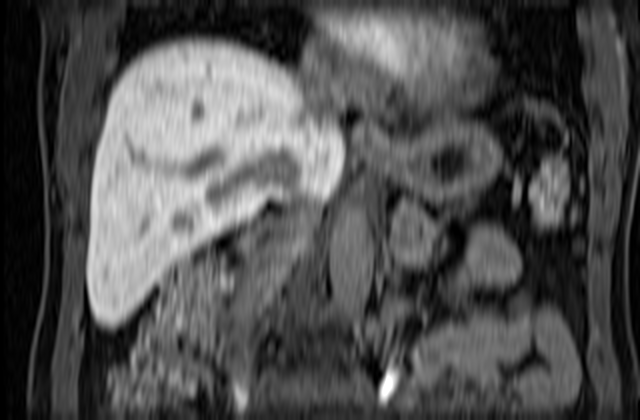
Liver MRI in the hepatobiliary phase after gadoxetic acid, coronal reformatted image.
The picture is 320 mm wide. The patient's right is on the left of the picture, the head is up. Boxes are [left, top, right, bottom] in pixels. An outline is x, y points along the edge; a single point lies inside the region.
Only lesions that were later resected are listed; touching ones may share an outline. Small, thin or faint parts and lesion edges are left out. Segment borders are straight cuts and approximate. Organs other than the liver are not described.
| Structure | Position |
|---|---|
| segment I | outline 313,119 334,119 343,134 343,173 328,195 311,195 308,188 299,188 296,162 288,159 288,154 294,152 294,141 300,138 300,126 310,126 |
| segment V | outline 94,147 291,147 291,152 231,167 231,175 267,176 269,194 263,208 245,216 242,223 229,223 214,244 199,244 192,258 175,258 120,328 99,328 86,278 |
| segment VIII | outline 165,42 234,42 247,56 260,56 271,70 278,70 299,92 293,99 299,113 299,138 293,146 94,146 112,85 126,75 135,56 162,49 |
No lesion that was later resected is cut by this slice.